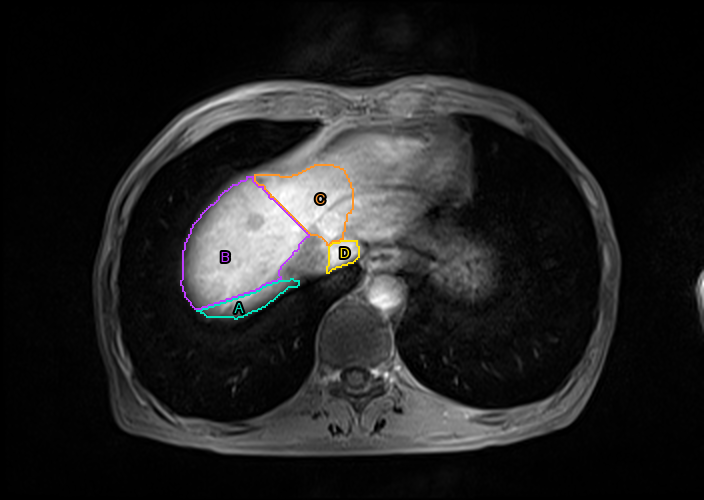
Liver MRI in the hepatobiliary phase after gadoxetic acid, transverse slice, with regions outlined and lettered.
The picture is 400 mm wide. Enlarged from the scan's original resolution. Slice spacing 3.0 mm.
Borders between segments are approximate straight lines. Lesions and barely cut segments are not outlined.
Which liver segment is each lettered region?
A: segment 7
B: segment 8
C: segment 4
D: segment 1